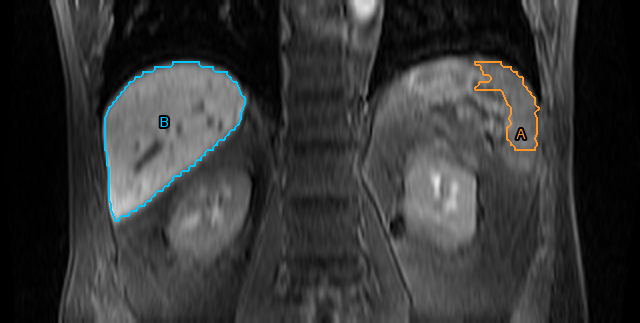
Gadoxetic acid (Gd-EOB-DTPA) enhanced liver MRI, hepatobiliary phase, coronal reformat, with lettered outlines.
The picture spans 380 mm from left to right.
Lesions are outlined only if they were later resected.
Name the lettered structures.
A: spleen
B: liver